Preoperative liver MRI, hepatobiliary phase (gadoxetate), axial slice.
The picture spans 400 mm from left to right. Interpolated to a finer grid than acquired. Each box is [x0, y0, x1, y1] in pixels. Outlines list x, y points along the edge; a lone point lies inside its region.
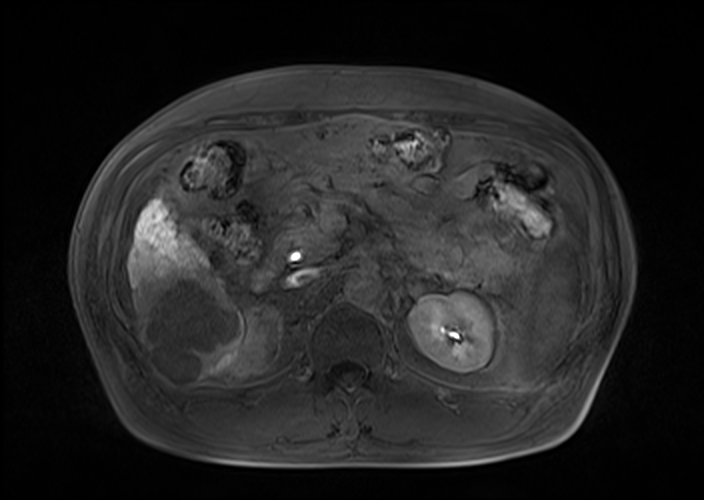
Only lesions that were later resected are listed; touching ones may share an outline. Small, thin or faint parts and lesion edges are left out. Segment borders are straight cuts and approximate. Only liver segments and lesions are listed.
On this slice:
- S5: outline 156,198 163,202 177,229 187,234 209,262 217,287 136,291 130,281 130,252 136,222 144,206
- S6: outline 190,288 219,288 243,318 243,341 235,359 223,371 176,385 154,367 138,313 136,292
- Focal liver lesion: outline 184,274 213,284 223,292 241,318 241,335 235,343 222,345 217,350 199,379 176,385 154,367 152,346 140,321 138,304 144,288; located in S6; measuring 64 mm on this slice; darker than the surrounding parenchyma